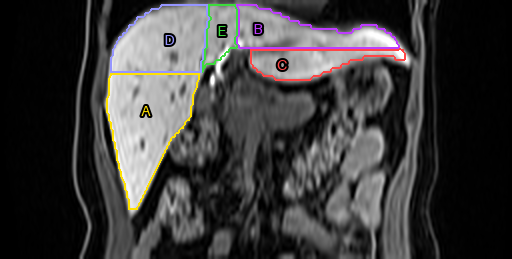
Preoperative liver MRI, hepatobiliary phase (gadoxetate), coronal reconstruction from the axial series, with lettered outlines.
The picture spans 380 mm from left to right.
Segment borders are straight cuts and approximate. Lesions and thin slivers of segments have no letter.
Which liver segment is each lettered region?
A: segment 5
B: segment 2
C: segment 3
D: segment 8
E: segment 4